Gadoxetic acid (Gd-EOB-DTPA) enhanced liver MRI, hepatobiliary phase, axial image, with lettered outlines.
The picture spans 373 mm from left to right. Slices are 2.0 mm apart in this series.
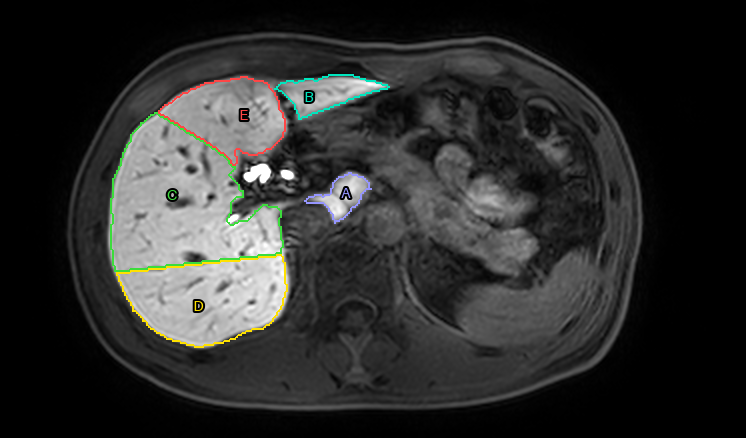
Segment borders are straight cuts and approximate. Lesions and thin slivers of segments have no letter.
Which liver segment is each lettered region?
A: segment 1
B: segment 3
C: segment 5
D: segment 6
E: segment 4